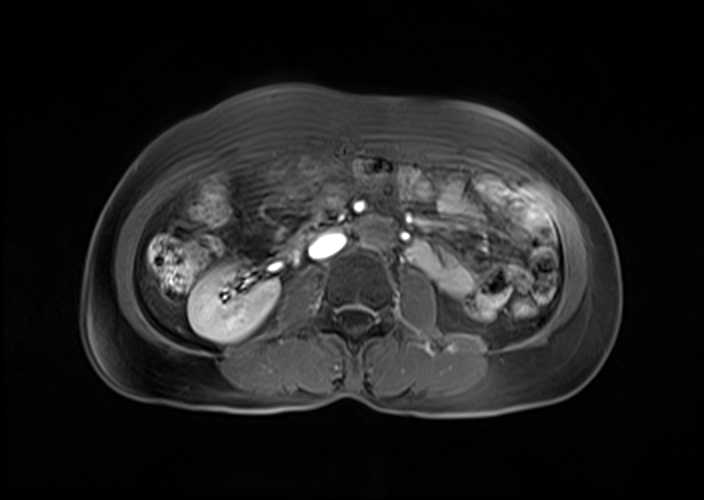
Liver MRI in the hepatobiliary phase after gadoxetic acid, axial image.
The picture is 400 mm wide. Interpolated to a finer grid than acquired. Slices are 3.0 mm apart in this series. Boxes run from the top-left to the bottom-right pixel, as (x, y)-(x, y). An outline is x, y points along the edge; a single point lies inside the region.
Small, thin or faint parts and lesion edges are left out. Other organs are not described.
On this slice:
- Right back muscle group (paraspinal): outline (280, 338) (333, 344) (341, 356) (341, 377) (334, 377) (333, 385) (321, 391) (301, 385) (291, 389) (258, 389) (236, 383) (222, 371) (220, 360) (228, 350) (244, 346) (275, 348) (280, 345)
- Left back muscle group (paraspinal): outline (394, 342) (415, 342) (428, 358) (437, 358) (448, 346) (467, 348) (487, 360) (487, 373) (473, 387) (449, 395) (428, 395) (425, 391) (410, 395) (411, 387) (397, 395) (384, 395) (368, 379) (366, 350)